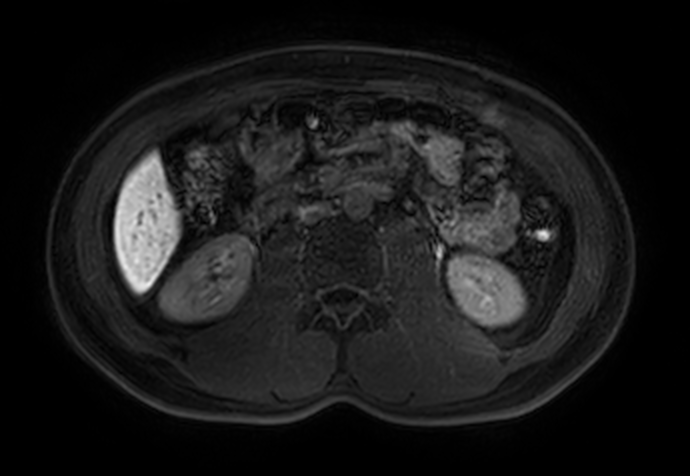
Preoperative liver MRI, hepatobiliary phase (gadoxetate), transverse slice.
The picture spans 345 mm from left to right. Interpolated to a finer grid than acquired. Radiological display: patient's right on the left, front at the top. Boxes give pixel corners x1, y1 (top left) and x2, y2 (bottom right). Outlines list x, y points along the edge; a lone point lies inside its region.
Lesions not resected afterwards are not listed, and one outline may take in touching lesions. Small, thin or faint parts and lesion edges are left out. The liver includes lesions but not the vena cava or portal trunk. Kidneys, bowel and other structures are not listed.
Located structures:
- Liver: outline 154,154 161,164 165,189 175,212 177,239 153,283 136,291 116,251 116,208 128,176
- Right back muscle group (paraspinal): outline 288,324 293,324 294,336 304,330 323,332 333,348 331,375 309,393 280,397 270,391 261,399 222,395 204,385 188,363 192,352 200,346 239,342 255,338 272,326 283,328
- Left back muscle group (paraspinal): outline 390,326 409,326 440,346 495,358 499,364 495,385 485,393 454,397 437,405 414,403 413,391 403,401 372,395 352,373 348,348 358,338 385,334